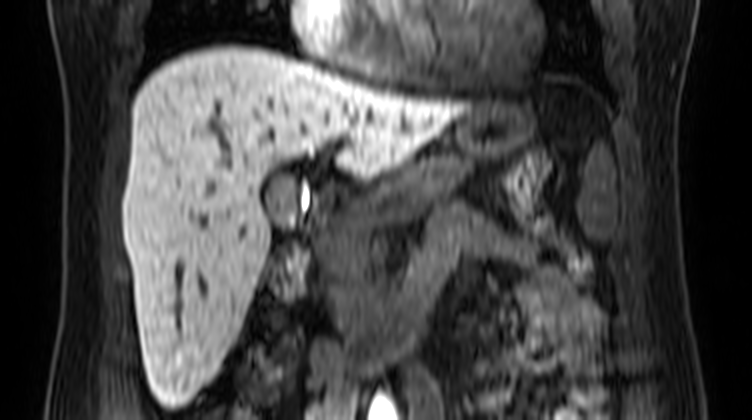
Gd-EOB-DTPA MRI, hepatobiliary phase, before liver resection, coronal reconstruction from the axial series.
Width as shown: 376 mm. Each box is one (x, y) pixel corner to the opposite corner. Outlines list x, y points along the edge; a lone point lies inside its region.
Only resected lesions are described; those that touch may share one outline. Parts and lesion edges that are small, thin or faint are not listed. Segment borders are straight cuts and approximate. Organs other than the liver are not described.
Located structures:
- Segment 2: outline 348,84 394,92 397,96 416,96 419,100 456,100 463,106 430,139 347,139 342,133 348,110
- Segment 3: outline 348,140 423,140 423,142 394,167 387,167 376,175 355,175 338,162 338,157
- Segment 4: outline 268,52 345,81 347,110 341,135 325,139 306,155 274,158
- Segment 5: outline 130,172 263,172 257,198 269,225 269,246 243,322 215,374 180,407 165,407 160,402 150,386 142,354 134,273 122,226 122,205
- Segment 8: outline 221,44 244,44 267,52 271,154 277,162 266,171 130,171 132,113 140,89 171,60
No lesion that was later resected is cut by this slice.